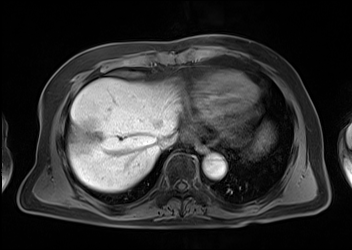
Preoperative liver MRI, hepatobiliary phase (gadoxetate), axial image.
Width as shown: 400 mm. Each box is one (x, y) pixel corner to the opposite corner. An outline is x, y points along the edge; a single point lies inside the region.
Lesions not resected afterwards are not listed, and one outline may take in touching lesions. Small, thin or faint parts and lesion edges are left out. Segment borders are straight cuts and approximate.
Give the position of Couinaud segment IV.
Outline 98,78 114,78 130,84 139,84 156,88 162,133 74,127 71,114 74,99 84,87.
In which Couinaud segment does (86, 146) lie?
Couinaud segment VIII.
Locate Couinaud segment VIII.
Outline 74,128 158,134 158,136 155,139 155,144 153,145 76,167 71,162 69,156 70,134.
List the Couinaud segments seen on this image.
Couinaud segments II, IV, VII and VIII.
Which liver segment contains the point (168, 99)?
Couinaud segment II.